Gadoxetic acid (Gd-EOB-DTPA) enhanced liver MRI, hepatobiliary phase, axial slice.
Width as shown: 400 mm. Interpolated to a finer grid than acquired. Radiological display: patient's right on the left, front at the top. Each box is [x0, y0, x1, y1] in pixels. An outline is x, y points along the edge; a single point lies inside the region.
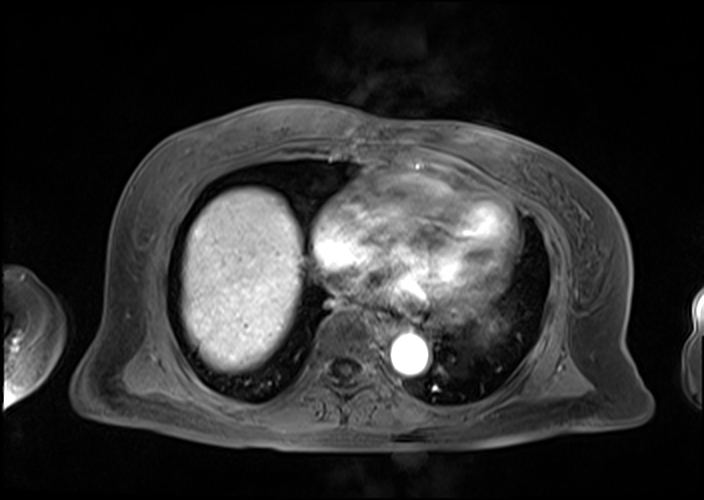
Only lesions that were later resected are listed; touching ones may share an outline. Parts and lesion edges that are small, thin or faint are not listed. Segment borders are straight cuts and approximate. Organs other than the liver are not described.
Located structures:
- Segment IV: outline 236,192 265,192 281,202 293,224 297,249 212,209 216,200
- Segment VII: outline 294,276 295,297 289,317 271,347 259,357 241,365 220,363 212,359 190,333 186,321 188,304
- Segment VIII: outline 210,208 297,250 295,275 188,303 186,274 190,242 196,222